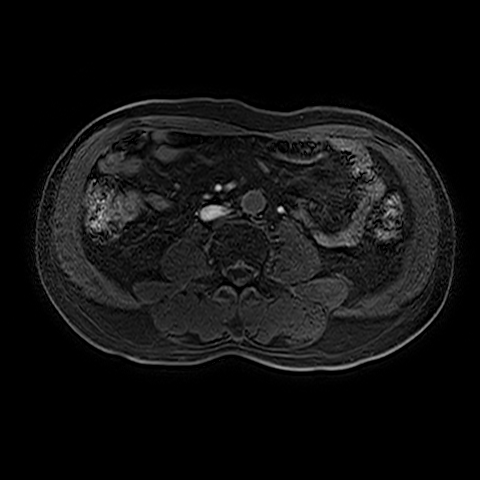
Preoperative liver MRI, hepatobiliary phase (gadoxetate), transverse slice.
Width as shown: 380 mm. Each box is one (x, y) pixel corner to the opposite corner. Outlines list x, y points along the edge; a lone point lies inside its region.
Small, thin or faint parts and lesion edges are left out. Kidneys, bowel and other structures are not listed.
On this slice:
- Right paraspinal muscle group (erector spinae): outline 190,283 202,285 208,296 227,298 232,302 230,325 218,337 202,340 197,332 188,330 181,334 174,334 162,329 155,322 155,309 172,295 186,293
- Left paraspinal muscle group (erector spinae): outline 282,293 306,303 315,304 323,311 326,327 317,339 305,345 294,346 283,337 274,338 270,343 261,343 250,333 240,315 244,300 271,303